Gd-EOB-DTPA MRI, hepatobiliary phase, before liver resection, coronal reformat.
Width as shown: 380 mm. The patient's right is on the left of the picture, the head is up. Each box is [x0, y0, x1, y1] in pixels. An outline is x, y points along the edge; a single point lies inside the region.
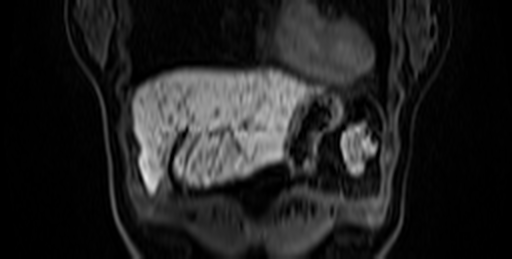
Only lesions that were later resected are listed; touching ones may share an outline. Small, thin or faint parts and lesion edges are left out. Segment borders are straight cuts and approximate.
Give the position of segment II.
Outline 208,70 276,70 279,74 288,74 291,78 296,78 298,82 320,86 321,93 308,94 306,98 296,102 290,114 196,114 206,89.
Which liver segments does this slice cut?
Segments II, III and IV.
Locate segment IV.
Outline 175,70 207,70 205,89 189,126 178,131 169,145 171,159 165,165 167,171 155,177 156,188 149,188 138,167 142,163 142,145 134,130 132,103 136,91 145,82.
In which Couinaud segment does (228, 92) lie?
Segment II.